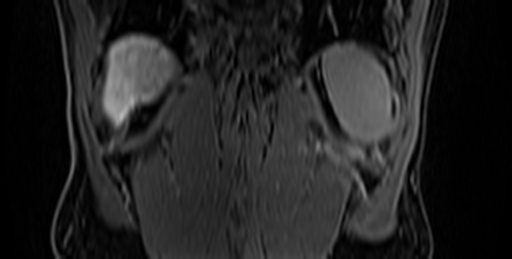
Preoperative liver MRI, hepatobiliary phase (gadoxetate), coronal reformat.
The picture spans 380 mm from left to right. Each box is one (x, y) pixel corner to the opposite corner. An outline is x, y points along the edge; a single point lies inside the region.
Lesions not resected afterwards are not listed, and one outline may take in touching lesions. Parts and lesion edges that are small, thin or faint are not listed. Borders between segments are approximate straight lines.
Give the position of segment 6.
Outline 105,81 175,83 169,84 166,88 157,88 155,91 159,94 158,100 149,100 147,104 135,104 135,112 129,112 127,116 118,120 116,116 108,116 112,110 108,108.
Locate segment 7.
Outline 115,40 152,40 161,49 169,49 163,55 175,63 166,64 165,67 171,69 173,77 179,79 110,80 112,65 108,61 112,53 108,49 116,47.
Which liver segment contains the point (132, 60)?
Segment 7.
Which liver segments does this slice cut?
Segments 6 and 7.
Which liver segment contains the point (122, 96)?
Segment 6.